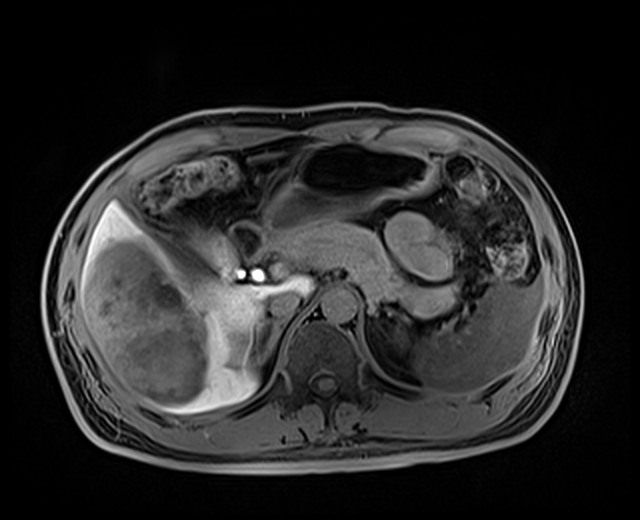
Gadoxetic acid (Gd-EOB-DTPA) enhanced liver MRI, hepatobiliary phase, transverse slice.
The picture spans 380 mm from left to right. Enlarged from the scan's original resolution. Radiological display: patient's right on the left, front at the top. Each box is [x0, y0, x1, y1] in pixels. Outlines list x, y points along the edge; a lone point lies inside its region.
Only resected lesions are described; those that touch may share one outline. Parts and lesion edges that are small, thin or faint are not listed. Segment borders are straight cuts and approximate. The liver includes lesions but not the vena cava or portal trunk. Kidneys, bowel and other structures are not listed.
The liver is seen at outline 110,204 117,204 129,221 161,250 175,275 198,294 210,286 251,286 265,290 251,325 234,333 231,338 231,365 255,378 255,389 245,399 203,411 166,411 134,395 106,365 84,321 82,292 90,244 and point (300, 284). Spleen: outline 498,284 507,284 521,294 517,319 505,341 477,369 463,377 432,379 418,375 414,364 420,342 429,340 437,344 446,332 459,336 480,311 482,298. The liver lesion is seen at outline 112,242 133,242 149,250 163,264 187,301 207,314 203,321 207,326 209,381 205,389 183,407 160,407 134,395 106,365 90,335 84,321 82,292 92,273 92,264, in segments V and VI, 107 mm across on this slice, darker than the surrounding parenchyma.